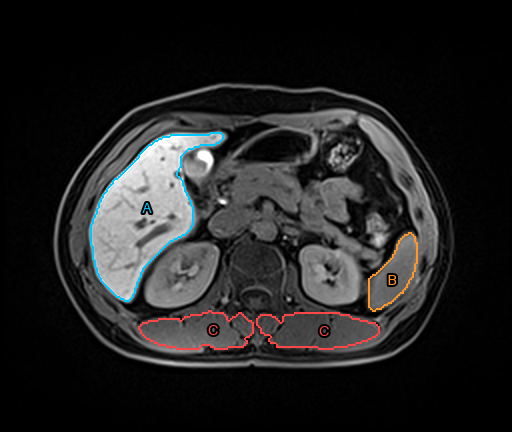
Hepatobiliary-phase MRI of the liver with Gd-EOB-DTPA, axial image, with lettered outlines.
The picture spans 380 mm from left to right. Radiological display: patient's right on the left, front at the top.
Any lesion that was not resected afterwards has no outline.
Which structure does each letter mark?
A: liver
B: spleen
C: back muscle group (paraspinal)